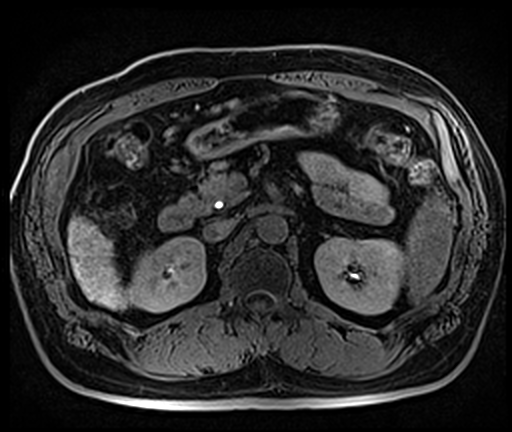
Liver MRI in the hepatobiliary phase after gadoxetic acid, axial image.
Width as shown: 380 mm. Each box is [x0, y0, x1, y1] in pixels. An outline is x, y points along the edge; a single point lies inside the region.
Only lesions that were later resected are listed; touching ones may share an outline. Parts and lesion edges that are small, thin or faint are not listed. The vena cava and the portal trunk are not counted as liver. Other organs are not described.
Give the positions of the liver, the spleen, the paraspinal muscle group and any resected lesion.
The liver lies at outline 74,218 87,222 111,242 109,263 115,270 119,287 125,296 123,307 108,307 88,299 84,293 76,277 68,245 68,228. The spleen occupies outline 432,200 441,202 445,206 447,225 451,228 451,247 447,254 445,267 431,289 425,295 412,295 410,291 410,256 412,255 410,253 410,242 412,241 412,232 418,216. The right paraspinal muscle group lies at outline 204,318 221,322 223,331 231,332 234,338 242,326 255,330 251,351 241,352 235,369 214,373 200,367 197,375 164,375 140,365 138,352 156,332 179,332 186,324. The left paraspinal muscle group occupies outline 300,322 321,322 328,330 339,332 344,342 354,332 375,336 383,346 383,359 375,369 361,373 330,375 311,365 298,369 282,359 277,347 272,349 266,330 283,326 289,334.